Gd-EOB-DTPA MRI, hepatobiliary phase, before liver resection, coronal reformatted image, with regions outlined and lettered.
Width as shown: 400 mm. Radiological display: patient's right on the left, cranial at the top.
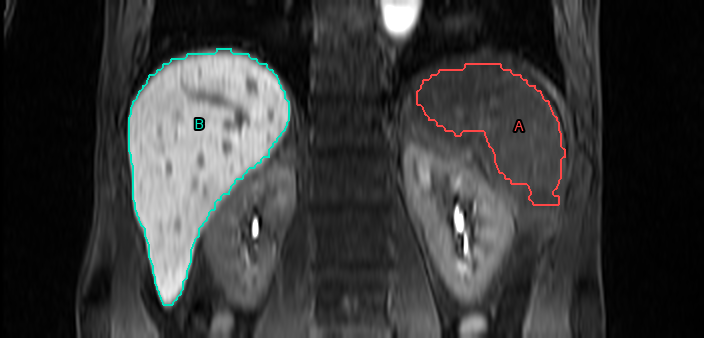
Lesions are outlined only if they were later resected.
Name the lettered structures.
A: spleen
B: liver